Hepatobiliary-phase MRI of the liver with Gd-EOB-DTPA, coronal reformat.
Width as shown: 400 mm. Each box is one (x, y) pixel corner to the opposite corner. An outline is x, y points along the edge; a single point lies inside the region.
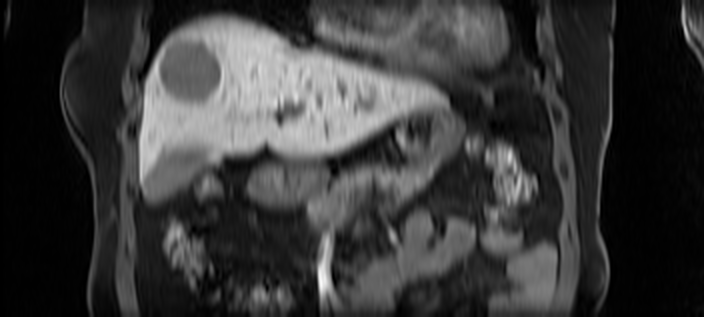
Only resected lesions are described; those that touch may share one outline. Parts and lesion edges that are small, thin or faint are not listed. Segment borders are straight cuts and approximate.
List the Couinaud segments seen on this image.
Segments II, III, IV, V and VIII.
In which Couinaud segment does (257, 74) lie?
Segment IV.
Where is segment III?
Outline 303,111 407,111 407,114 395,115 392,121 386,121 384,126 363,136 360,142 343,147 340,152 325,152 323,157 284,157 270,144 284,122 292,122.
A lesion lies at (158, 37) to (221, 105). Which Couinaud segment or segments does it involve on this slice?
Segment VIII.
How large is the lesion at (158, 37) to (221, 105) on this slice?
About 43 mm.
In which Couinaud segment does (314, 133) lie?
Segment III.
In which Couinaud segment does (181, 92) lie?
Segment VIII.